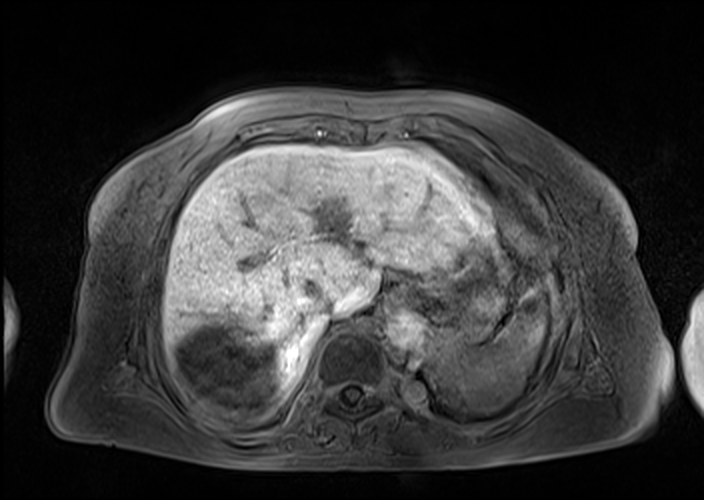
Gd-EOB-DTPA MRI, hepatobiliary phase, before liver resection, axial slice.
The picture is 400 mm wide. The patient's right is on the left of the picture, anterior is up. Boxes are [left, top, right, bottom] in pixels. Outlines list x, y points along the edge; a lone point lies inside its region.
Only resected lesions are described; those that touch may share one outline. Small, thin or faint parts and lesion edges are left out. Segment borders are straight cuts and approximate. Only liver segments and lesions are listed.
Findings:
- S1: outline 342,262 375,268 379,272 379,287 367,307 338,317 332,313 332,304 322,297 320,278
- S2: outline 386,146 409,146 435,156 487,214 491,220 489,235 478,239 455,263 435,273 400,273 387,267 350,261 344,150 377,150
- S4: outline 270,146 343,148 349,261 330,267 321,277 212,175 222,162 236,154
- S7: outline 288,310 319,310 323,327 285,395 265,415 245,425 220,425 196,411 172,379 164,318
- S8: outline 208,174 319,278 319,287 308,281 303,292 308,298 321,300 323,305 319,309 162,315 164,276 174,230 188,196
- Lesion: outline 202,322 229,322 253,330 277,346 281,389 269,411 255,421 245,425 220,425 202,415 174,383 172,350; located in S7; 66 mm across on this slice; darker than the surrounding parenchyma